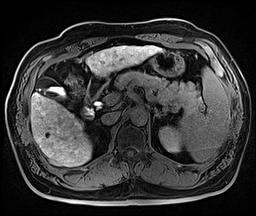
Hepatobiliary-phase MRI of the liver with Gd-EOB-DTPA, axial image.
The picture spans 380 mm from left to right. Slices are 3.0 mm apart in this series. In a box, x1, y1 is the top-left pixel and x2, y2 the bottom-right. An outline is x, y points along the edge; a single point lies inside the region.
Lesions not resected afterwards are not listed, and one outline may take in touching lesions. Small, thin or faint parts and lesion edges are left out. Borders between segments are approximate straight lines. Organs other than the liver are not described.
{"S3": "outline 146,45 152,45 161,49 151,55 149,55 138,63 134,63 131,65 124,66 119,69 112,70 105,75 100,75 95,73 86,61 87,58 95,53 112,47", "S5": "outline 35,93 52,100 63,107 68,112 72,114 74,118 81,124 81,128 34,136 31,123 31,99 33,94", "S6": "outline 79,129 81,129 83,134 88,140 91,146 91,151 90,157 85,162 73,166 57,165 52,163 47,155 41,149 34,137 36,136", "hepatic lesion": "outline 114,54 116,54 117,55 117,57 116,58 114,58 113,57 113,55; lying in S3; measuring 8 mm on this slice"}